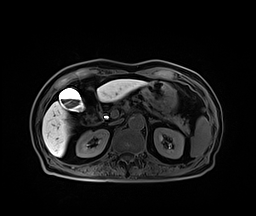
Preoperative liver MRI, hepatobiliary phase (gadoxetate), axial image.
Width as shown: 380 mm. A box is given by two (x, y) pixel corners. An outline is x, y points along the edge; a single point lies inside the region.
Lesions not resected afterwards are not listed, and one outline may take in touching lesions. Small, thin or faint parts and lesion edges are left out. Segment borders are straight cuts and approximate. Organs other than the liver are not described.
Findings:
- Segment III: outline (117, 79) (140, 80) (145, 82) (145, 84) (130, 90) (117, 99) (110, 101) (102, 101) (99, 98) (97, 92) (98, 88) (110, 81)
- Segment V: outline (55, 102) (57, 102) (65, 111) (66, 123) (68, 125) (68, 127) (43, 126) (44, 116) (51, 105)
- Segment VI: outline (42, 127) (68, 128) (68, 135) (65, 142) (64, 150) (60, 156) (54, 155) (47, 147) (42, 133)